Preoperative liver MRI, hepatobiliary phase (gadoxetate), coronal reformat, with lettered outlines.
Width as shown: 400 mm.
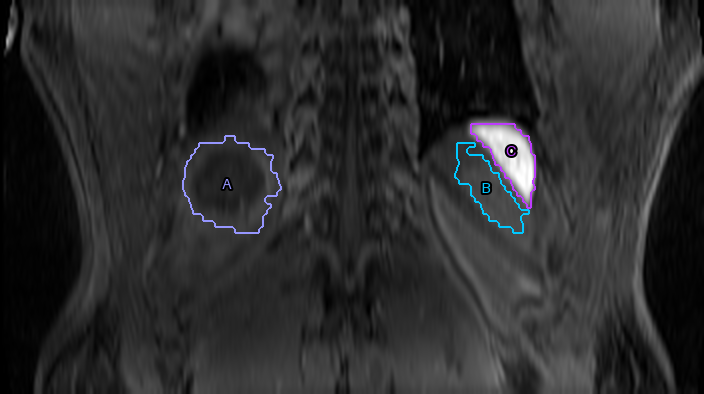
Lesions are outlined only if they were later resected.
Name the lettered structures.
A: focal liver lesion (later resected)
B: spleen
C: liver